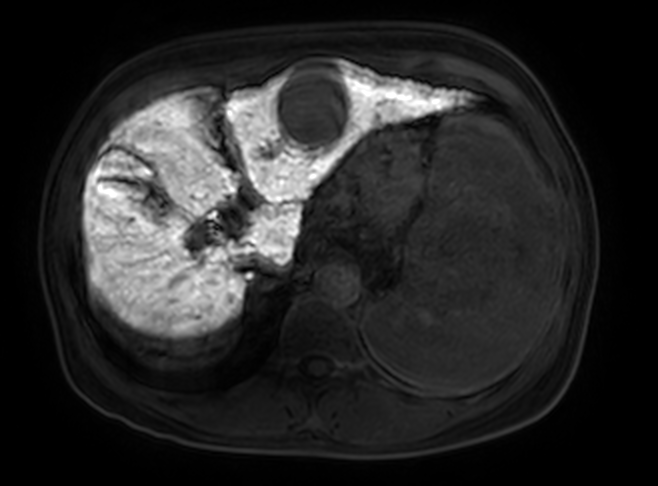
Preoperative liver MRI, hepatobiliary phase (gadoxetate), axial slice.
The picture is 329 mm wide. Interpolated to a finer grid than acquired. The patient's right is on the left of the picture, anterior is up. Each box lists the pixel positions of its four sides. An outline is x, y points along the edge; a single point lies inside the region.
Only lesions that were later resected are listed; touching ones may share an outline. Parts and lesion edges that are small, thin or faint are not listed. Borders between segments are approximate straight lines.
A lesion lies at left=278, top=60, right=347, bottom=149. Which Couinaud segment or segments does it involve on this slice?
Couinaud segment III.
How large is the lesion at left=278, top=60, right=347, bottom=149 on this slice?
About 46 mm.
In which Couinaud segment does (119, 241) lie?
Couinaud segment V.
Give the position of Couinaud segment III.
Outline (310, 60) (337, 60) (406, 82) (463, 90) (483, 103) (452, 105) (372, 129) (347, 155) (339, 158) (309, 195) (299, 201) (268, 201) (246, 177) (236, 134) (226, 119) (226, 108) (238, 90) (263, 86) (270, 78).
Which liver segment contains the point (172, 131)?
Couinaud segment IV.
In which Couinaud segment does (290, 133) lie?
Couinaud segment III.
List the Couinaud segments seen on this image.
Couinaud segments I, III, IV, V and VI.
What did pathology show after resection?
Hepatocellular carcinoma.